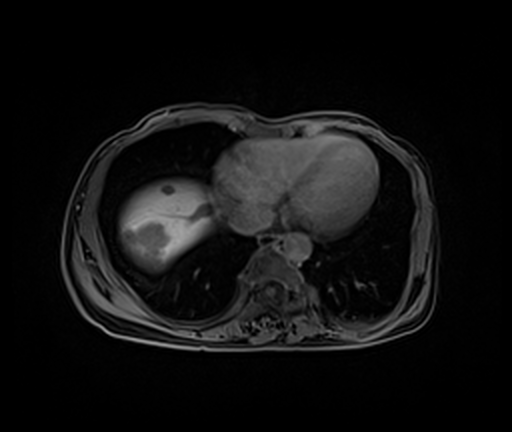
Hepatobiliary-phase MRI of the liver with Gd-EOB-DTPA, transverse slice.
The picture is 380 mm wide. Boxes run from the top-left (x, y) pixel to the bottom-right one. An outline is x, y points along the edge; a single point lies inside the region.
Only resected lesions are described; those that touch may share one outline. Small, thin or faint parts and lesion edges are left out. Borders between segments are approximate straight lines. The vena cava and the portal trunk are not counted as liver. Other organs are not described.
{"liver": "outline 174,182 205,188 217,202 217,217 187,247 172,255 161,267 156,267 153,271 144,271 138,262 122,249 122,216 130,200 142,190", "focal liver lesion 1": "outline 142,222 161,222 165,226 165,235 169,238 159,265 153,271 144,271 138,262 122,249 122,234 126,230 135,230; in segment VII; 39 mm across on this slice; hypointense to the surrounding liver", "focal liver lesion 2": "outline 164,184 171,184 173,186 173,193 171,195 166,195 163,191 160,191 160,186 163,186; measuring 11 mm on this slice; hypointense to the surrounding liver"}